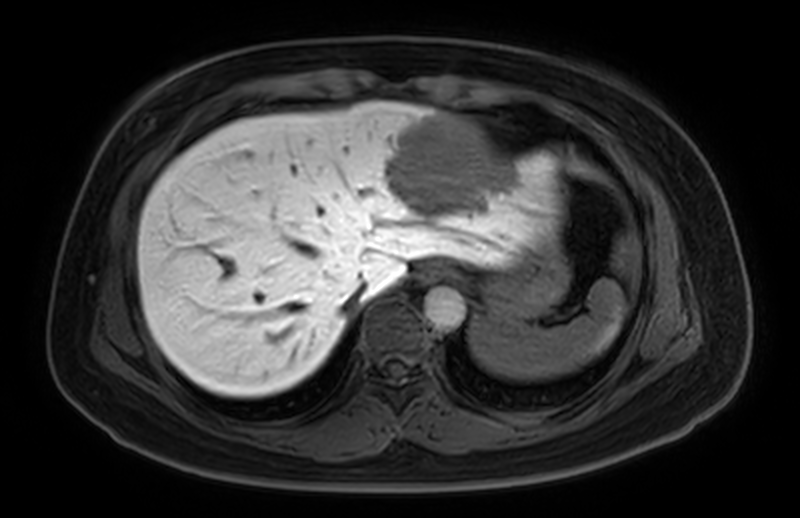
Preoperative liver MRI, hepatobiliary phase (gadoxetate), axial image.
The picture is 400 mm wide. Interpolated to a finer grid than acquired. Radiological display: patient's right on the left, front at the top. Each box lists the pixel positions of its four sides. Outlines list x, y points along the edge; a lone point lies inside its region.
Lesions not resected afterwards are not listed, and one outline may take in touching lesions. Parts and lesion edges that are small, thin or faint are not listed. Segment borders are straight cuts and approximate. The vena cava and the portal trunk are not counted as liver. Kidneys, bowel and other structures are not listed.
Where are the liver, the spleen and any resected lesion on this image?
The liver occupies box left=138, top=102, right=559, bottom=395 and outline (614, 306) (619, 306) (621, 308) (621, 321) (619, 322) (619, 329) (617, 330) (615, 337) (607, 344) (607, 349) (603, 353) (598, 353) (596, 351) (598, 349) (598, 342) (602, 339) (604, 332) (610, 327) (610, 324) (612, 323) (612, 318) (614, 317) (614, 310) (612, 308). Spleen: outline (600, 282) (611, 282) (617, 288) (621, 309) (613, 333) (587, 363) (555, 375) (532, 377) (504, 373) (480, 357) (472, 341) (476, 326) (502, 336) (519, 334) (526, 328) (563, 328) (564, 324) (588, 315) (590, 294) and box left=614, top=236, right=635, bottom=273. The lesion occupies left=384, top=114, right=521, bottom=217, lying in Couinaud segment II, measuring 70 mm on this slice, hypointense to the surrounding liver.